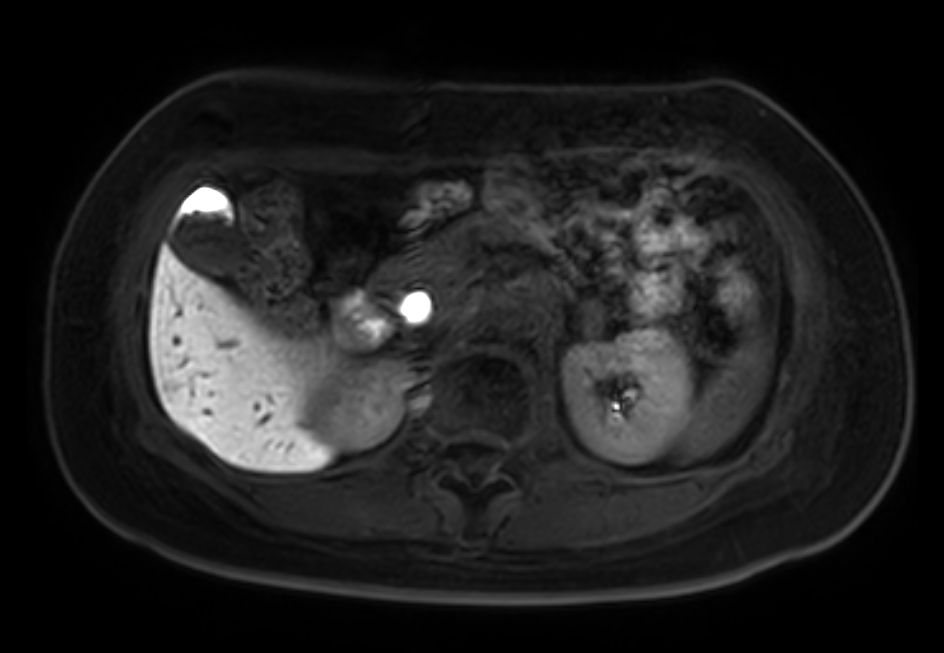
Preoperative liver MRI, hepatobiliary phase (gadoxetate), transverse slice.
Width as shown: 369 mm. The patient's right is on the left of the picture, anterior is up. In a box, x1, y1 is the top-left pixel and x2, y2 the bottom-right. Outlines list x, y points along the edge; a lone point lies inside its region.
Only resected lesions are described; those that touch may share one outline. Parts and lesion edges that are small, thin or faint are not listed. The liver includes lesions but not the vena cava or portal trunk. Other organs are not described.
The liver occupies x1=151 y1=249 x2=335 y2=470. The spleen occupies outline 751,332 762,339 767,353 760,394 752,409 744,414 744,421 725,441 688,461 683,456 683,443 699,417 702,395 710,390 710,383 722,374 722,368 737,355. The right paraspinal muscle group (erector spinae) occupies x1=255 y1=469 x2=462 y2=535. The left paraspinal muscle group (erector spinae) lies at x1=486 y1=480 x2=700 y2=547.